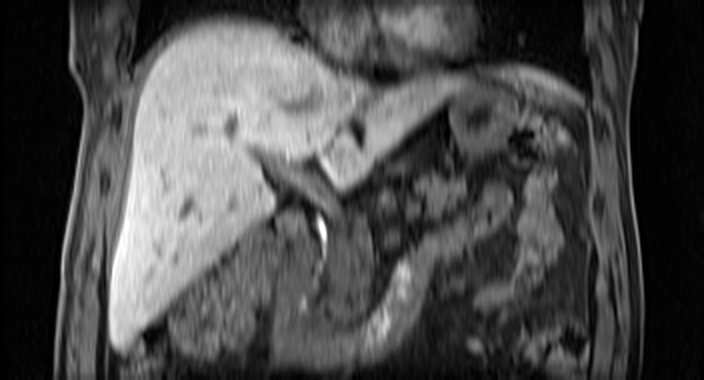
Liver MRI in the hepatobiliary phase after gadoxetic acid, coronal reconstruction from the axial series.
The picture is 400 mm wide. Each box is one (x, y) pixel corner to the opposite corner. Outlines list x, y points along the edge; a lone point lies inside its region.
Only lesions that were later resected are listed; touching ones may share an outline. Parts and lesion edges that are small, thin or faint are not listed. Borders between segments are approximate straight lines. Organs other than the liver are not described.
{"segment I": "outline 343,121 349,122 357,141 369,154 371,167 360,184 355,184 344,194 337,194 336,186 324,172 314,148 325,132 331,127 340,127", "segment II": "outline 405,79 470,79 471,83 465,83 454,94 445,94 438,105 414,126 409,126 397,141 365,142 360,120 364,114 364,90 369,95 384,95 387,90 396,90", "segment III": "outline 363,142 393,143 393,146 389,147 386,152 381,152 378,157 371,158 370,154 362,146", "segment IV": "outline 298,53 310,53 337,79 346,79 348,84 362,84 363,114 359,120 343,120 340,126 331,126 310,152 305,152 302,157 292,157 292,138 304,120 298,98", "segment V": "(110, 153) to (275, 347)", "segment VIII": "(134, 21) to (303, 152)"}
No resected lesion lies on this slice.